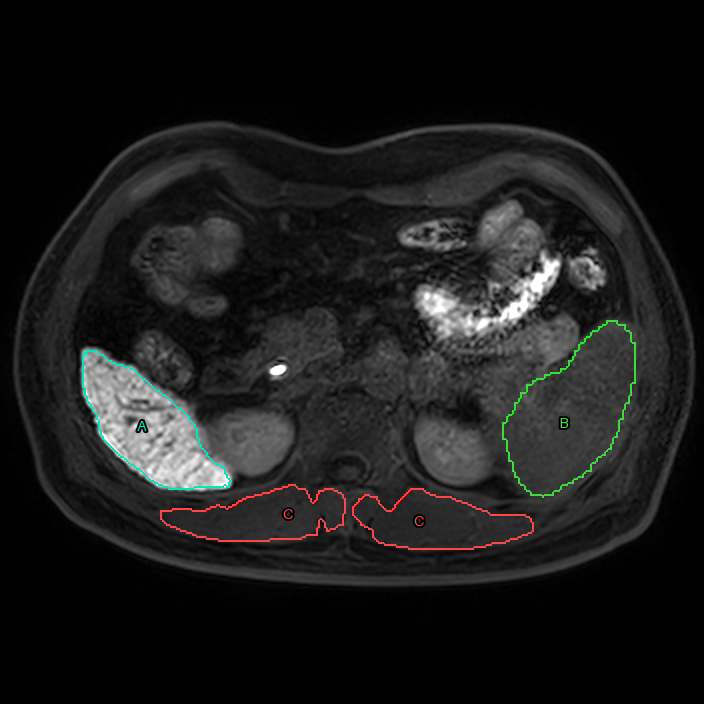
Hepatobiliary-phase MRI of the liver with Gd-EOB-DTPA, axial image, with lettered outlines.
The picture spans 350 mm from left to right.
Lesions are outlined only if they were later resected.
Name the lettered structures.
A: liver
B: spleen
C: paraspinal muscle group (erector spinae)